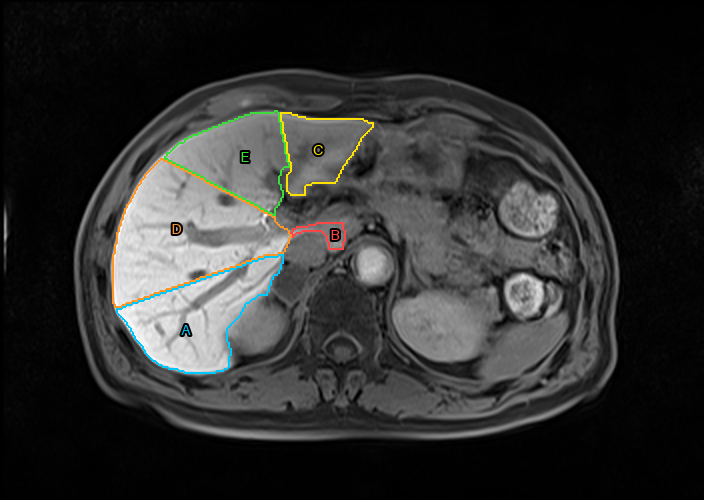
Gadoxetic acid (Gd-EOB-DTPA) enhanced liver MRI, hepatobiliary phase, axial image, with lettered outlines.
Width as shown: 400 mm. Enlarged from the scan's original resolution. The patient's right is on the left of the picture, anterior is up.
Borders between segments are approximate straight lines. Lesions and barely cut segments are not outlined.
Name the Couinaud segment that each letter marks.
A: segment VII (right posterior section, superior)
B: segment I (caudate lobe)
C: segment III (left lateral section, inferior)
D: segment VIII (right anterior section, superior)
E: segment IV (left medial section)